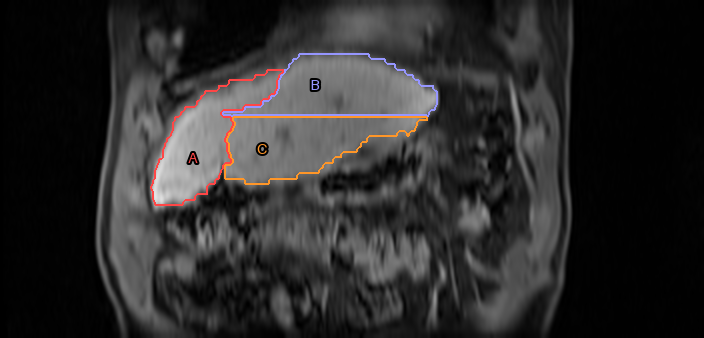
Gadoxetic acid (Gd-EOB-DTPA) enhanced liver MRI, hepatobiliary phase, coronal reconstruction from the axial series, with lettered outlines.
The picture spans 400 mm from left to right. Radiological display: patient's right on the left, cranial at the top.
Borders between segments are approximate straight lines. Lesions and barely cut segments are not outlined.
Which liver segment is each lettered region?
A: Couinaud segment IV
B: Couinaud segment II
C: Couinaud segment III